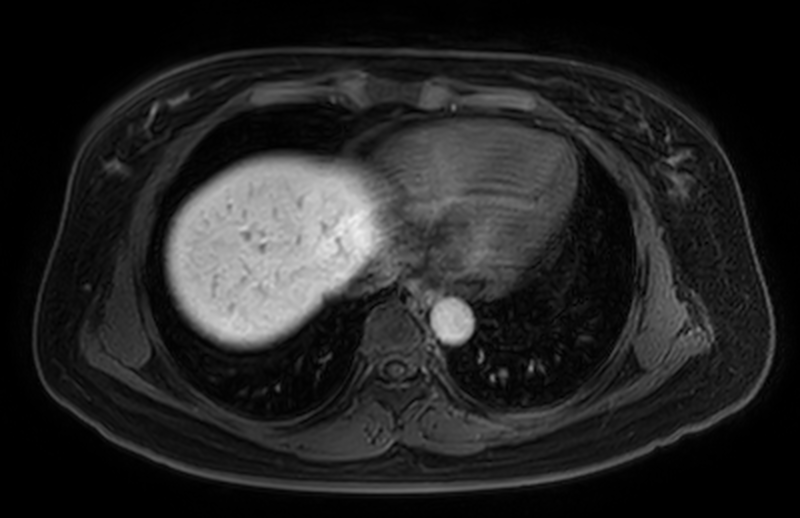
Preoperative liver MRI, hepatobiliary phase (gadoxetate): 9 axial slices through the liver, ordered from head to feet.
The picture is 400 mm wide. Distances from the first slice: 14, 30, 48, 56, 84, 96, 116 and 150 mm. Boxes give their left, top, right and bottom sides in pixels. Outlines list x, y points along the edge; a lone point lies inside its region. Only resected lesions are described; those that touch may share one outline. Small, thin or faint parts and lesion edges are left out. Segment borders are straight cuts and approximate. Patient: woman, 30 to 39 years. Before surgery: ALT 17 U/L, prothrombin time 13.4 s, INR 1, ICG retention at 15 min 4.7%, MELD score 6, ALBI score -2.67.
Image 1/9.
Shows S4, S7 and S8.
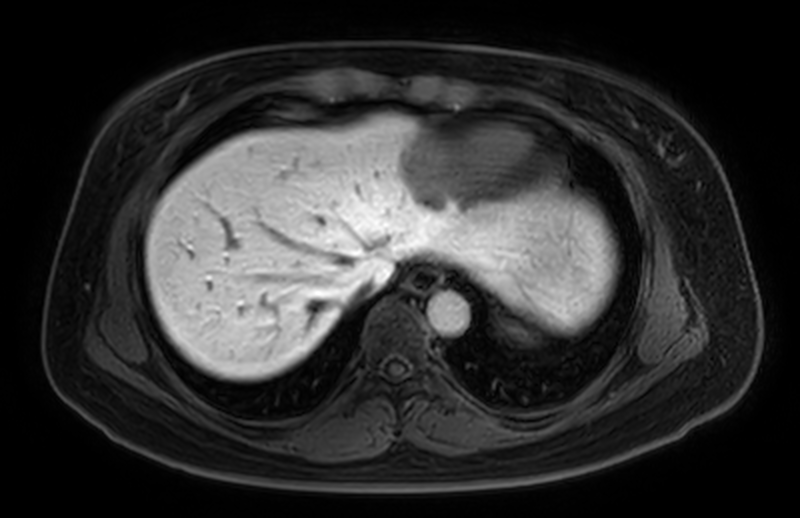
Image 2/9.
Shows S1, S2, S4, S7 and S8. Focal liver lesion at outline (422, 134) (441, 138) (474, 172) (496, 182) (515, 184) (519, 188) (517, 197) (480, 201) (467, 213) (462, 213) (453, 199) (441, 211) (426, 209) (406, 191) (402, 181) (402, 160), lying in S2, measuring 61 mm on this slice, darker than the surrounding parenchyma.
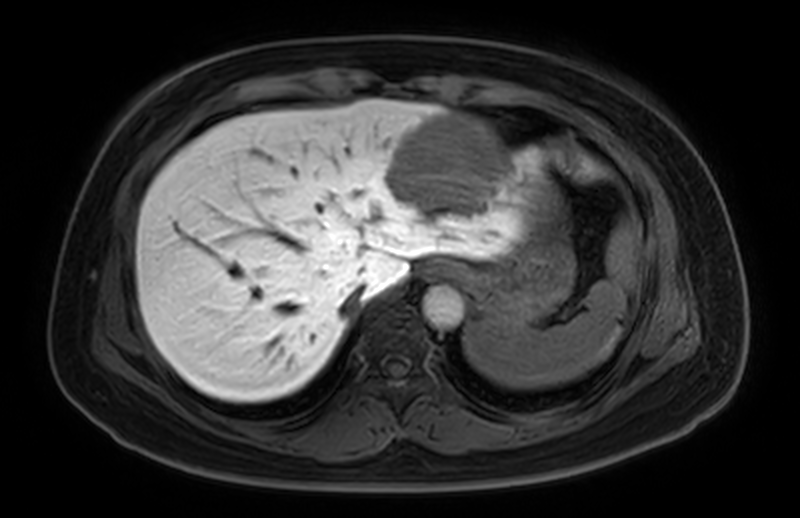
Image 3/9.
Shows S1, S2, S4, S7 and S8. Focal liver lesion at left=386, top=114, right=521, bottom=223, in S2, measuring 68 mm on this slice, hypointense to the surrounding liver.
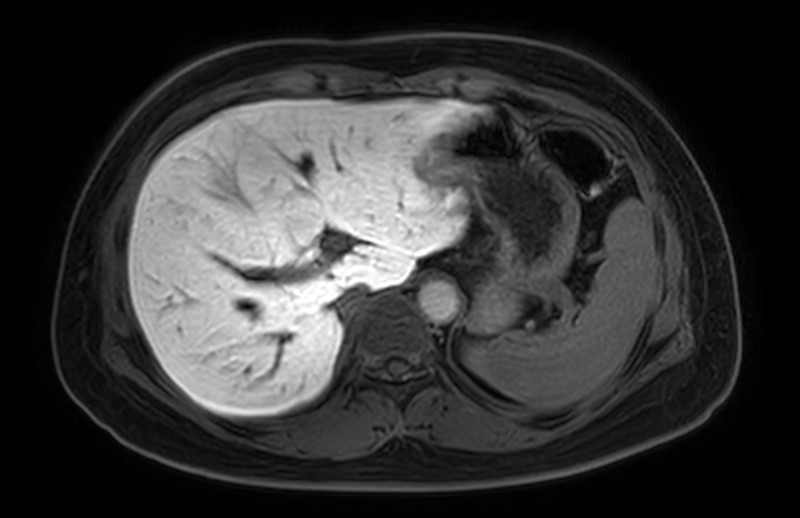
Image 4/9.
Shows S1, S3, S4, S5 and S6. Focal liver lesion at left=412, top=132, right=469, bottom=199, in S3, 34 mm across on this slice, darker than the surrounding parenchyma.
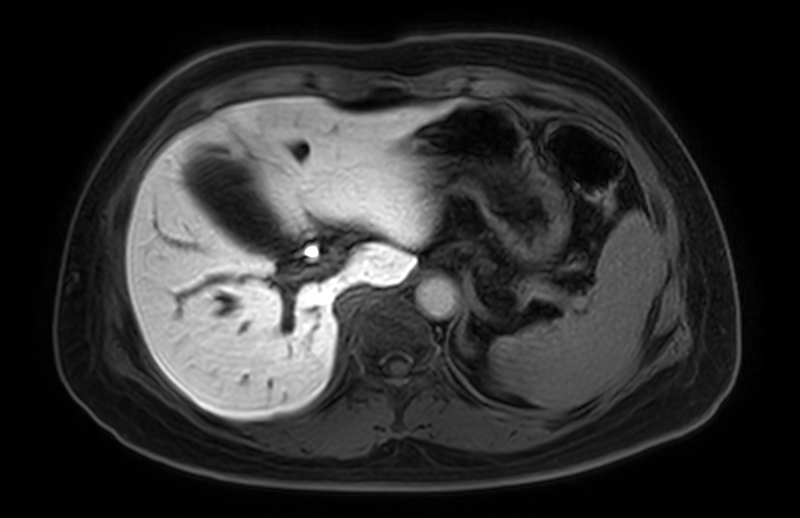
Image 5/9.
Shows S1, S3, S4, S5 and S6.
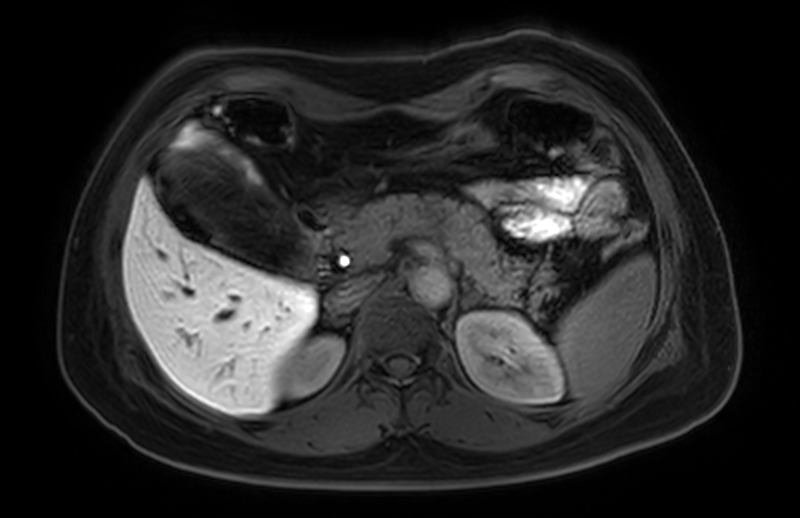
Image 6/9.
Shows S5 and S6.
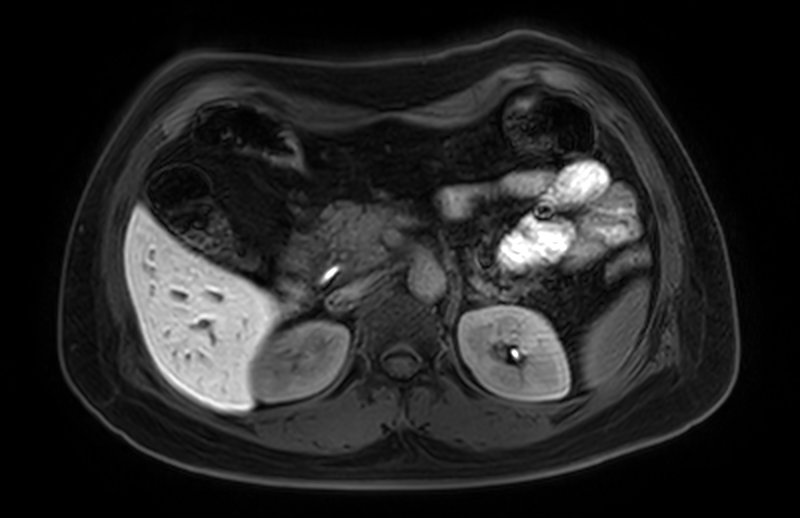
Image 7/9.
Shows S5 and S6.
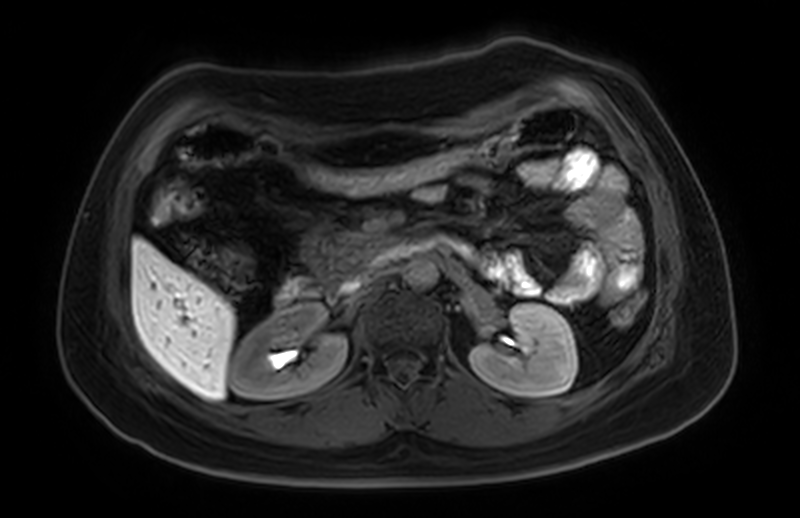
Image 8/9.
Shows S5 and S6.
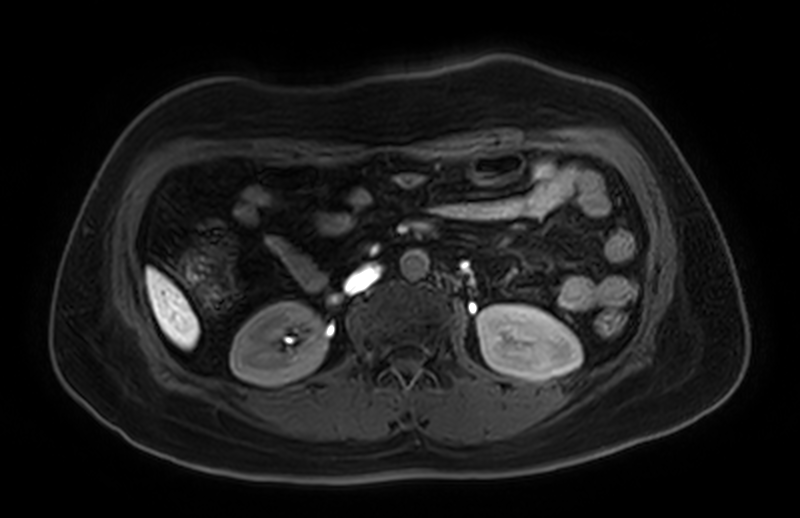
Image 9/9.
Shows the liver.
Summary: focal liver lesion in S2, extending into S3, up to 70 mm across; later resected. Pathology result on record: hepatocellular adenoma.
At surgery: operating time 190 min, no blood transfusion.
No post-hepatectomy liver failure of grade B or C was recorded.